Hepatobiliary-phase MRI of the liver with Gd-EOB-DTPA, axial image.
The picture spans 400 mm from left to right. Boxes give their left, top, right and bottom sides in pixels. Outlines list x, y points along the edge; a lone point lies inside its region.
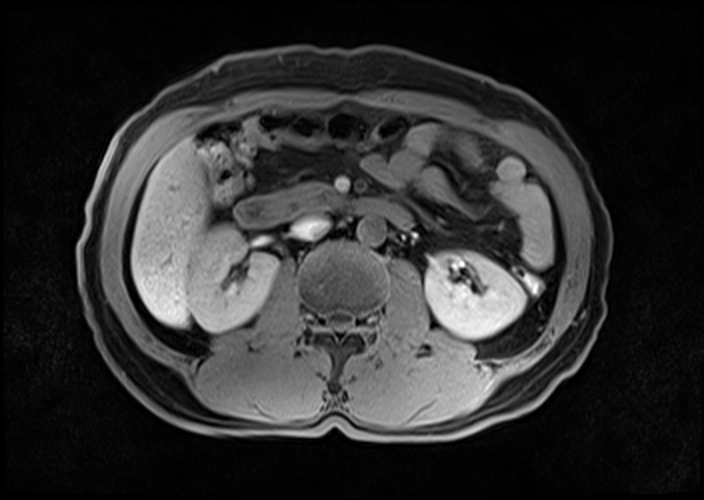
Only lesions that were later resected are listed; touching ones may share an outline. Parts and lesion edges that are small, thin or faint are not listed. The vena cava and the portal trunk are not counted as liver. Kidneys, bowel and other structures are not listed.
The liver lies at left=132, top=136, right=209, bottom=325. The right back muscle group (paraspinal) occupies left=196, top=336, right=331, bottom=417. The left back muscle group (paraspinal) lies at left=340, top=340, right=489, bottom=423.
No resected lesion lies on this slice.